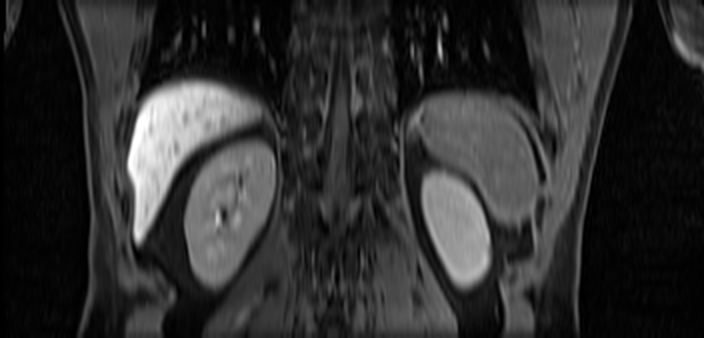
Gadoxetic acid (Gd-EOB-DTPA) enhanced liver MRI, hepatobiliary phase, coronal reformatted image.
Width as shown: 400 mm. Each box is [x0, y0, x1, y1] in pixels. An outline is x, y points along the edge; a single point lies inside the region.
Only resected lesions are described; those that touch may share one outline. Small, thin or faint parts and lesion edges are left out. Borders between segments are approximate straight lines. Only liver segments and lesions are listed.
Couinaud segment VI lies at (151, 162). Couinaud segment VII is seen at (188, 107).